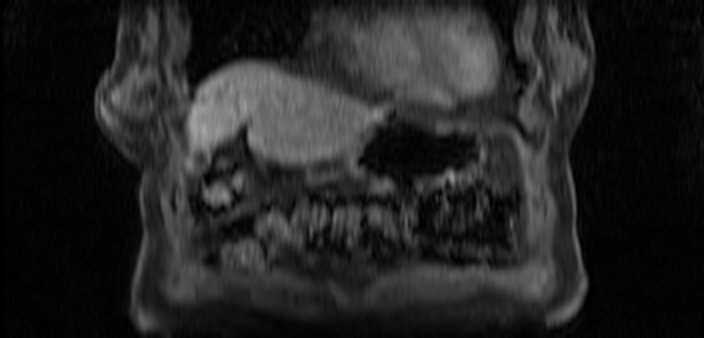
Preoperative liver MRI, hepatobiliary phase (gadoxetate), coronal reformat.
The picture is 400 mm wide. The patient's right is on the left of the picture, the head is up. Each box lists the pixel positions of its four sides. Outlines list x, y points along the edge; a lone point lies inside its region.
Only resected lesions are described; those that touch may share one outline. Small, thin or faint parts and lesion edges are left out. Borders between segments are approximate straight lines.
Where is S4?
Outline (229, 69) (268, 69) (273, 79) (290, 79) (293, 85) (299, 85) (301, 93) (287, 110) (265, 120) (254, 131) (239, 126) (235, 135) (229, 136) (220, 147) (191, 147) (184, 130) (190, 101) (209, 79) (226, 74).
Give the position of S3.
Outline (283, 111) (382, 111) (383, 120) (377, 120) (369, 128) (368, 136) (361, 136) (358, 142) (352, 142) (342, 152) (327, 152) (325, 157) (303, 157) (300, 163) (277, 163) (274, 157) (256, 157) (248, 132) (254, 132).
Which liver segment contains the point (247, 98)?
S4.
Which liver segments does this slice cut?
S2, S3 and S4.